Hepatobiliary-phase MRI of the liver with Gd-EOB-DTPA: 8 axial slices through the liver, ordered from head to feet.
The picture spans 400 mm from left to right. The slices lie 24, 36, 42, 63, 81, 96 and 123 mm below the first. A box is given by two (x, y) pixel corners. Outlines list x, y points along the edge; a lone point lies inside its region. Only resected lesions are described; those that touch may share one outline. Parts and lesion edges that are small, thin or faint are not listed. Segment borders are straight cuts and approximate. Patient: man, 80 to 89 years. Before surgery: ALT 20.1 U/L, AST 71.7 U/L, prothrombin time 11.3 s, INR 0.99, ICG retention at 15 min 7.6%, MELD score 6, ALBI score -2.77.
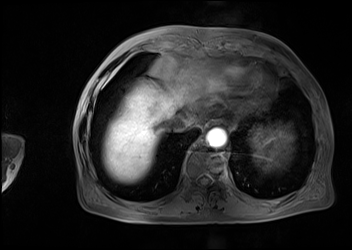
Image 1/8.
Cuts S2, S4, S7 and S8.
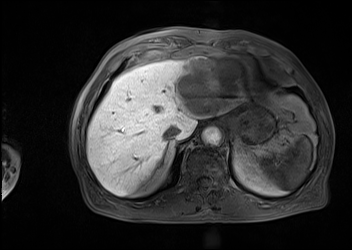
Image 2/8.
Cuts S1, S2, S4, S7 and S8. Lesion at (178, 57)-(240, 116), in S2, measuring 77 mm on this slice, hypointense to the surrounding liver.
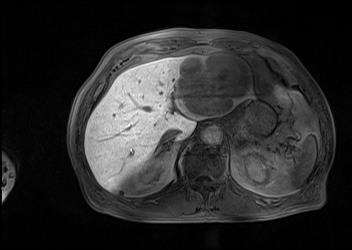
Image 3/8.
Cuts S1, S2, S4, S7 and S8. Lesion at (175, 54)-(251, 117), located in S2, longest diameter 91 mm here, hypointense to the surrounding liver.
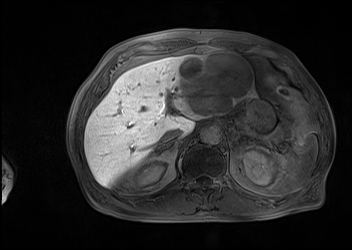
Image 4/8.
Cuts S1, S2, S4, S7 and S8. Lesion at (178, 52)-(254, 116), lying in S2, measuring 88 mm on this slice, hypointense relative to the liver.
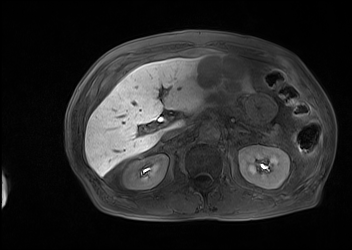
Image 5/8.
Cuts S1, S3, S4, S5 and S6. Lesion at (195, 56)-(246, 106), located in S3, 64 mm across on this slice, hypointense to the surrounding liver.
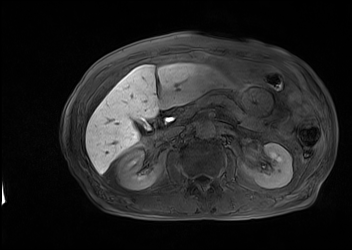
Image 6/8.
Cuts S3, S4, S5 and S6.
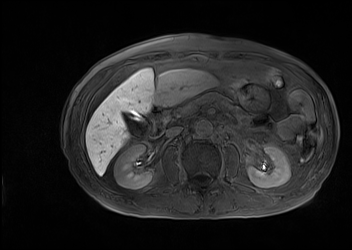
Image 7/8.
Cuts S3, S4, S5 and S6.
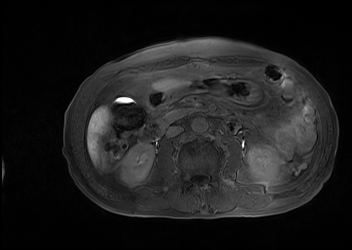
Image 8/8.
Cuts the liver.
Overall: lesion in S2 with extension into S3, up to 91 mm across; later resected. Histology of the resected specimen: hepatocellular carcinoma. Non-tumoral liver on pathology: fibrosis or cirrhosis.
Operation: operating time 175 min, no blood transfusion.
No post-hepatectomy liver failure of grade B or C was recorded.